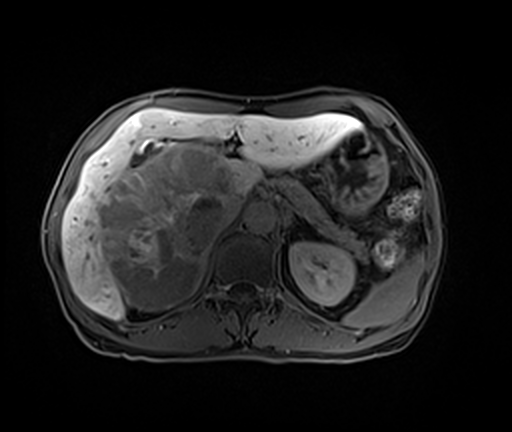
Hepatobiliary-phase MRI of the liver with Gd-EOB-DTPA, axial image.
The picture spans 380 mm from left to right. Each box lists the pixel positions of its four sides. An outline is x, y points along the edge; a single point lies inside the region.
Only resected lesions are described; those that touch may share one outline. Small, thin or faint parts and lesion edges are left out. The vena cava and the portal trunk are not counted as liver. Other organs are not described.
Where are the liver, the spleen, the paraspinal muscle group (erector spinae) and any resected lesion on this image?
Liver: outline (150, 108) (262, 118) (343, 114) (365, 131) (352, 133) (299, 171) (260, 163) (263, 177) (249, 195) (235, 196) (233, 213) (211, 246) (207, 273) (197, 289) (159, 311) (128, 303) (121, 317) (108, 319) (82, 305) (72, 287) (62, 243) (64, 212) (90, 158) (128, 116). Spleen: outline (418, 252) (423, 254) (421, 277) (415, 288) (413, 299) (401, 317) (387, 323) (376, 323) (375, 325) (346, 327) (342, 323) (348, 312) (353, 312) (364, 300) (367, 300) (372, 292) (382, 285) (382, 282) (401, 272). Right paraspinal muscle group (erector spinae): left=130, top=310, right=237, bottom=345. The left paraspinal muscle group (erector spinae) is seen at left=248, top=306, right=355, bottom=349. Focal liver lesion: left=98, top=144, right=235, bottom=311, longest diameter 132 mm here, hypointense to the surrounding liver.